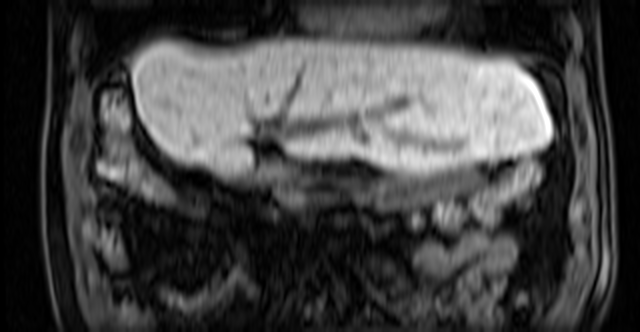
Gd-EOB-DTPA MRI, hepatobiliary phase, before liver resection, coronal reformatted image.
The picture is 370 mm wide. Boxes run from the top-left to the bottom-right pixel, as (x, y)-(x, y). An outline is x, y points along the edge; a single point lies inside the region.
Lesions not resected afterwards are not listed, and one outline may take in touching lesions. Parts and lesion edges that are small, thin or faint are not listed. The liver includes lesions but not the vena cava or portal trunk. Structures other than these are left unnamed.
The liver occupies (134, 42)-(551, 175).
No lesion that was later resected is cut by this slice.